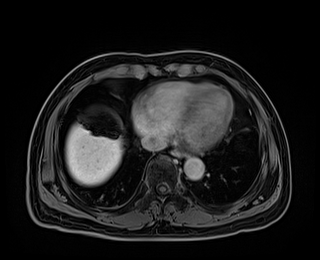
Liver MRI in the hepatobiliary phase after gadoxetic acid: 6 axial images, cranial to caudal.
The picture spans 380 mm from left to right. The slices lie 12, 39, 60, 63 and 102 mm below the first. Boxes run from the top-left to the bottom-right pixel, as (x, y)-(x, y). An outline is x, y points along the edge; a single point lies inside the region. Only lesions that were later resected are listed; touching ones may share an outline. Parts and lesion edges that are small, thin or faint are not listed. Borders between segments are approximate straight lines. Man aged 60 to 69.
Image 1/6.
Cuts segments VII and VIII.
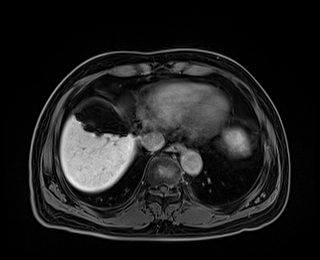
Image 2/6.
Cuts segments II, VII and VIII.
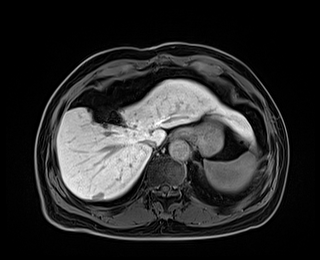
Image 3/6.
Cuts segments I, II, IV, VII and VIII.
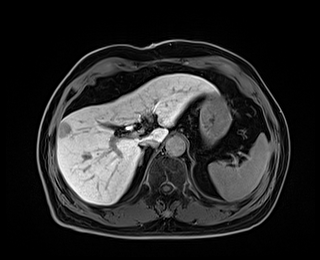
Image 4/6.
Cuts segments I, III, IV, V and VI. Hepatic lesion at (58, 120)-(74, 139), located in segment V, measuring 26 mm on this slice, hypointense to the surrounding liver.
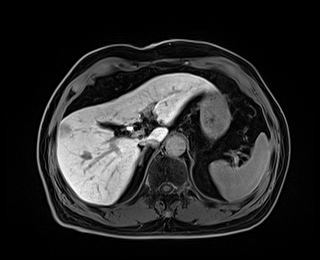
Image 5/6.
Cuts segments I, III, IV, V and VI. Hepatic lesion at (59, 122)-(74, 139), in segment V, longest diameter 24 mm here, darker than the surrounding parenchyma.
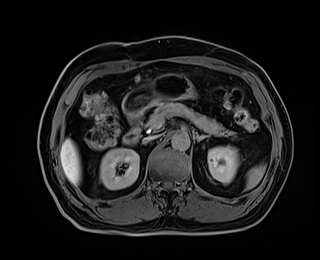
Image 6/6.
Cuts the liver.
Impression: hepatic lesion in segment V, partly also segment VIII, up to 26 mm across; later resected. Pathology after resection: hepatocellular carcinoma. Pathology of the surrounding liver: fibrosis or cirrhosis.